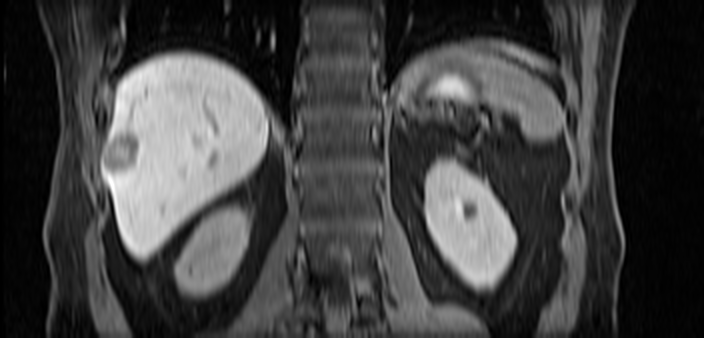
Gd-EOB-DTPA MRI, hepatobiliary phase, before liver resection, coronal reformat.
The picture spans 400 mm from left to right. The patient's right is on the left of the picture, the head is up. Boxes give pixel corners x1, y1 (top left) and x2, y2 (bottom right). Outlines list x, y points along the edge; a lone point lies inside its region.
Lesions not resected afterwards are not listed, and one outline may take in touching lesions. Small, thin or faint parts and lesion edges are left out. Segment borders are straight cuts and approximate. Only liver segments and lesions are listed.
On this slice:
- Segment VI (right posterior section, inferior): (158, 176)
- Segment VII (right posterior section, superior): (179, 89)
- Focal liver lesion: x1=102 y1=127 x2=139 y2=173; in segment VI; 30 mm across on this slice; hypointense relative to the liver